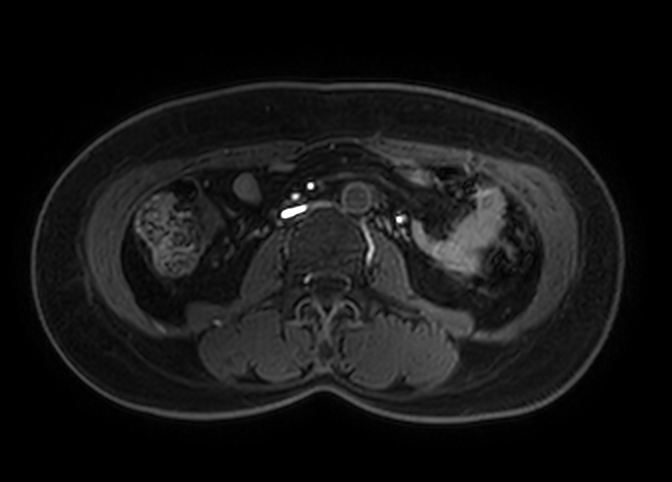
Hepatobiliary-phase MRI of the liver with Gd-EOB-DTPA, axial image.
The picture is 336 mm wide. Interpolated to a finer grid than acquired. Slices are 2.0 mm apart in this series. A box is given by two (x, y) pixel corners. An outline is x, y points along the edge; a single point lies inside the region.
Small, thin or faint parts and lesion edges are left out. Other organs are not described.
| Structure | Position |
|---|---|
| right paraspinal muscle group | outline (270, 310) (277, 312) (277, 333) (282, 340) (288, 318) (297, 318) (311, 332) (311, 363) (300, 365) (295, 379) (262, 379) (251, 363) (245, 377) (230, 373) (227, 379) (220, 379) (204, 367) (200, 342) (206, 334) (254, 312) |
| left paraspinal muscle group | outline (376, 314) (397, 314) (427, 324) (455, 346) (455, 365) (431, 387) (408, 385) (401, 377) (391, 387) (354, 383) (344, 359) (346, 336) (361, 330) |